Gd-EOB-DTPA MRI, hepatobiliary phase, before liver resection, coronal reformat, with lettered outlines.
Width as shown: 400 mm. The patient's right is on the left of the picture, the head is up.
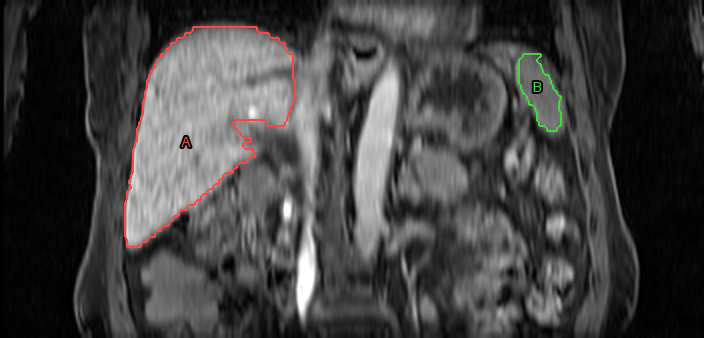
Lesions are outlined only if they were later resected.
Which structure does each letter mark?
A: liver
B: spleen